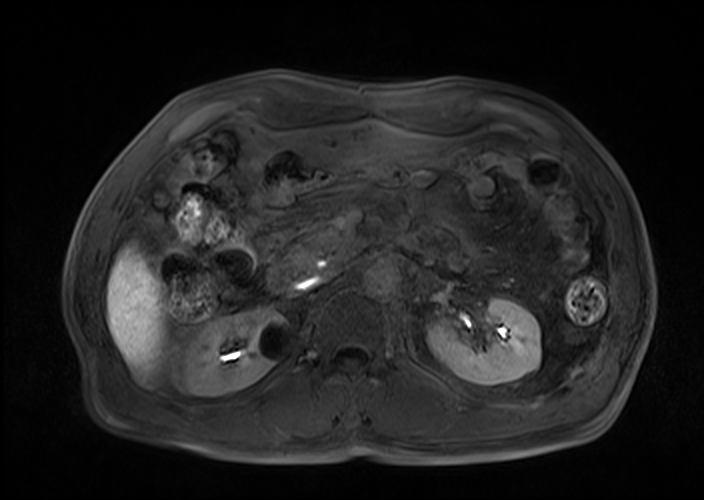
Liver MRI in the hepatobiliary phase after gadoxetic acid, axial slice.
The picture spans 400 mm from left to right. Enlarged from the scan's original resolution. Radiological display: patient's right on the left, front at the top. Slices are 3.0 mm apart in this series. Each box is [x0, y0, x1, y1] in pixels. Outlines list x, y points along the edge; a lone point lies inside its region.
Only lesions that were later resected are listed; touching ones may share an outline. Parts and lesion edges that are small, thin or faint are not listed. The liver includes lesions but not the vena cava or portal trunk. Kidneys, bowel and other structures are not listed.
The liver is seen at outline 126,254 139,258 155,280 161,339 157,361 145,375 140,375 128,363 110,325 110,282 118,262. Right paraspinal muscle group: (292, 412). The left paraspinal muscle group lies at (409, 410).
This slice passes through no resected lesion.